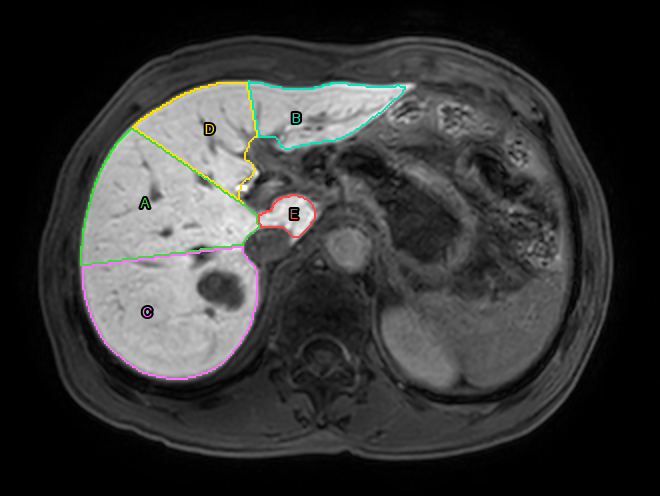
Gd-EOB-DTPA MRI, hepatobiliary phase, before liver resection, axial slice, with regions outlined and lettered.
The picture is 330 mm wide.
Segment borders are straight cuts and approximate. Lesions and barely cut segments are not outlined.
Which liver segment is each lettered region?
A: segment VIII
B: segment III
C: segment VII
D: segment IV
E: segment I